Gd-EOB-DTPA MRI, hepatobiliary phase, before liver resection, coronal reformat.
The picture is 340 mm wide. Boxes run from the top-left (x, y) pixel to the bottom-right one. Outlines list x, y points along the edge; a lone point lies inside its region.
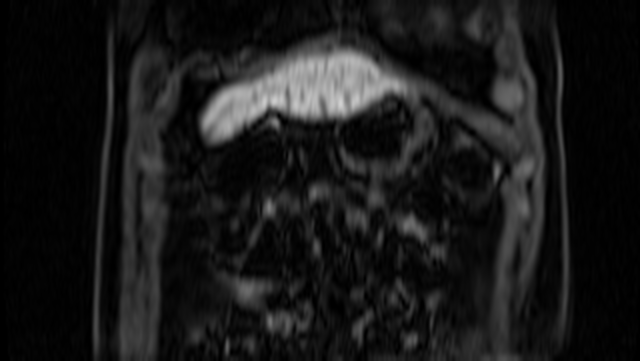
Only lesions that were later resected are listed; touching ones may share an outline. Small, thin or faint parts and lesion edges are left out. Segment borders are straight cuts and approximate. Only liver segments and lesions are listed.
S2: (348, 81). S4 is seen at (229, 113).
No resected lesion lies on this slice.